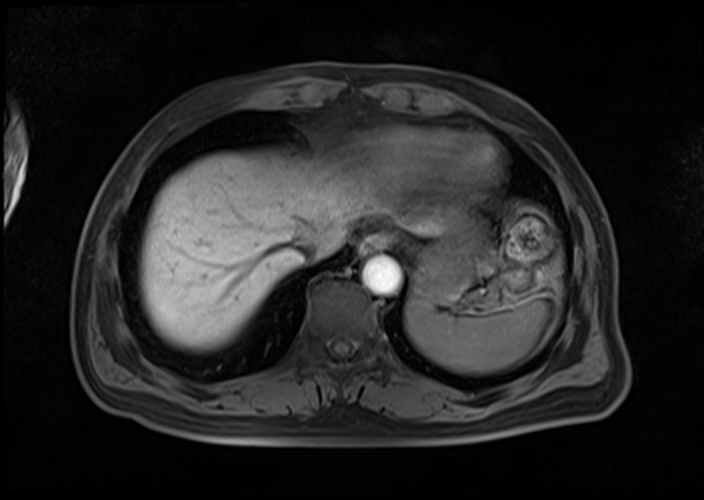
Preoperative liver MRI, hepatobiliary phase (gadoxetate), axial image.
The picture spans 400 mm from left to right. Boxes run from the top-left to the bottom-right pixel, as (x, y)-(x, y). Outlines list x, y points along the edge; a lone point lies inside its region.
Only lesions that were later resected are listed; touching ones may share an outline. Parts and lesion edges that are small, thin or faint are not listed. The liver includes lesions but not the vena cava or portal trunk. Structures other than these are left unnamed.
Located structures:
- Liver: outline (246, 156) (305, 160) (323, 166) (334, 178) (351, 184) (357, 197) (347, 215) (333, 218) (339, 237) (331, 243) (308, 231) (307, 217) (297, 224) (293, 245) (301, 252) (301, 265) (268, 287) (225, 341) (186, 345) (160, 327) (144, 293) (148, 224) (160, 192) (176, 174) (206, 158) and point (421, 230)
- Spleen: outline (536, 302) (545, 306) (545, 313) (533, 345) (517, 359) (492, 363) (491, 367) (462, 367) (446, 361) (420, 345) (410, 329) (412, 306) (423, 306) (454, 320) (481, 320) (488, 314) (523, 310) (526, 304)